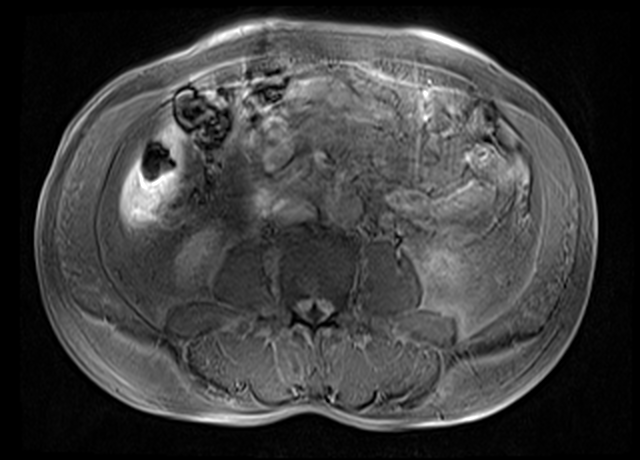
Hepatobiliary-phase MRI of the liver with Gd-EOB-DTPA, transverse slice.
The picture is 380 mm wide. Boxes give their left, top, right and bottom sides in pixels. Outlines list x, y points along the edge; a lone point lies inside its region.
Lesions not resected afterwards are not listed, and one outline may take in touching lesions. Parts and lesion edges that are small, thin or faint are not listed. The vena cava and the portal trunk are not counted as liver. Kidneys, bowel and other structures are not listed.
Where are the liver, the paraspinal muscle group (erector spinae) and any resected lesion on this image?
The liver is seen at left=122, top=130, right=181, bottom=223. Right paraspinal muscle group (erector spinae): left=188, top=334, right=305, bottom=401. The left paraspinal muscle group (erector spinae) lies at left=322, top=342, right=435, bottom=407.
No resected lesion lies on this slice.